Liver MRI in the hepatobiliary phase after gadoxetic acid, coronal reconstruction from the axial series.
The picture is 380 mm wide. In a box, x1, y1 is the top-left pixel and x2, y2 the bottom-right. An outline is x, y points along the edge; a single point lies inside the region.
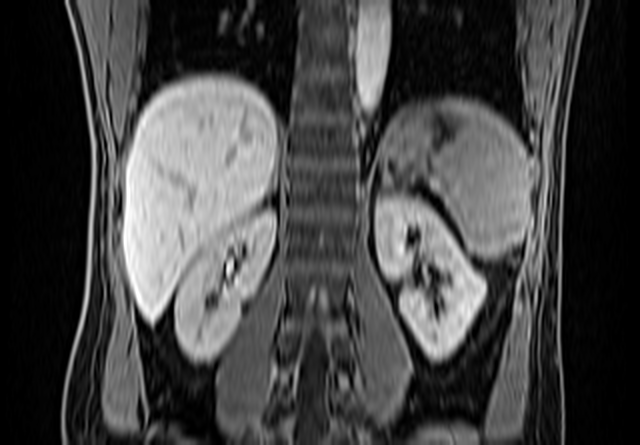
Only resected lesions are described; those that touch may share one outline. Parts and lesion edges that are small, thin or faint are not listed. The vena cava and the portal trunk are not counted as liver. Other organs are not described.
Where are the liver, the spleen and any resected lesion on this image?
The liver occupies outline 205,71 240,76 261,92 275,132 275,165 269,173 267,195 249,206 243,216 235,216 226,227 220,227 216,237 207,237 193,249 161,317 149,323 134,302 132,284 126,276 122,233 130,147 144,107 160,87 179,76 202,76. The spleen is seen at outline 447,101 478,101 498,111 513,127 517,150 529,163 521,241 504,257 483,257 466,241 462,218 454,216 454,203 436,180 434,158 462,130 450,110 436,109.
This slice passes through no resected lesion.